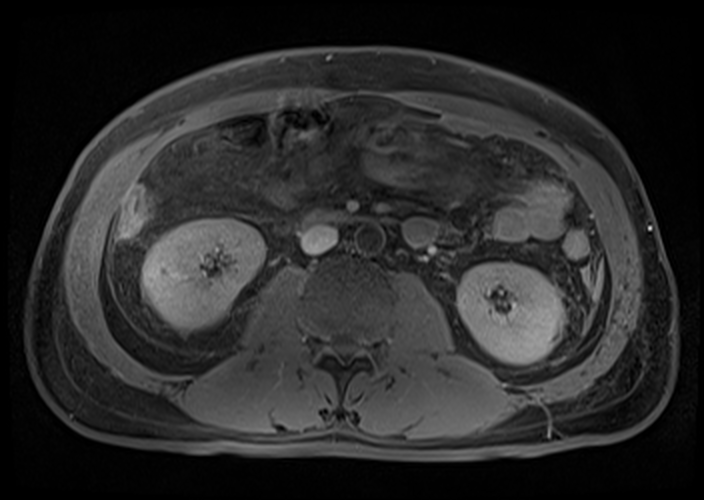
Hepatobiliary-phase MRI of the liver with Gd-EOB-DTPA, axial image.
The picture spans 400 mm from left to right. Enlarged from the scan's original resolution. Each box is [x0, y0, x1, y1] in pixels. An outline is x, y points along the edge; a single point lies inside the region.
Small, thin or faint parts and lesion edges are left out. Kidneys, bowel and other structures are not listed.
Right paraspinal musculature: [188, 346, 337, 431]. The left paraspinal musculature occupies [344, 360, 509, 439].